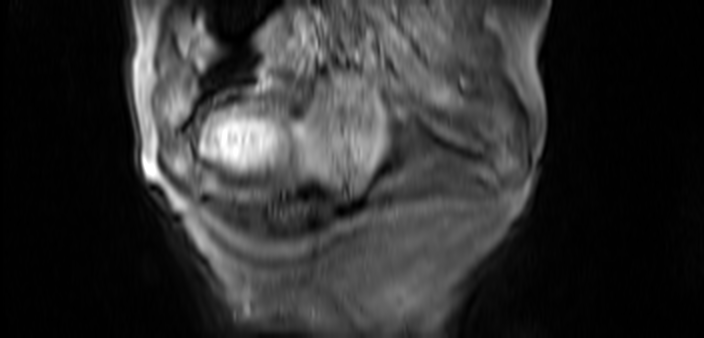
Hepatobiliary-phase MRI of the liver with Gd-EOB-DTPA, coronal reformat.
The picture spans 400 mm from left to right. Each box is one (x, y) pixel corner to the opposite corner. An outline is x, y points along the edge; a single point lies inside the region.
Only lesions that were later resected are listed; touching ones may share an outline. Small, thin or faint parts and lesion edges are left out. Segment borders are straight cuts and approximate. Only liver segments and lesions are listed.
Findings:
- Couinaud segment IV: (206, 116) to (287, 173)
No resected lesion lies on this slice.